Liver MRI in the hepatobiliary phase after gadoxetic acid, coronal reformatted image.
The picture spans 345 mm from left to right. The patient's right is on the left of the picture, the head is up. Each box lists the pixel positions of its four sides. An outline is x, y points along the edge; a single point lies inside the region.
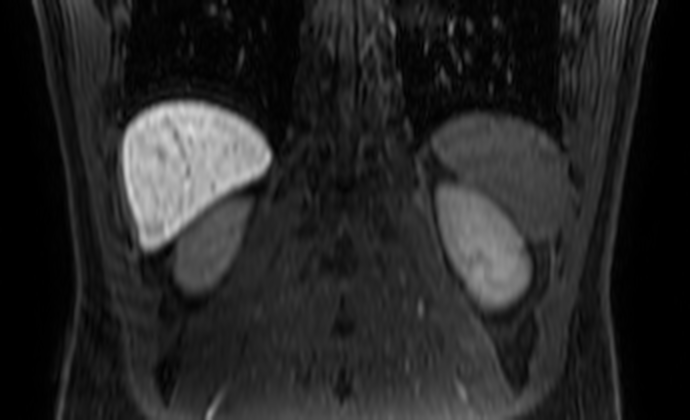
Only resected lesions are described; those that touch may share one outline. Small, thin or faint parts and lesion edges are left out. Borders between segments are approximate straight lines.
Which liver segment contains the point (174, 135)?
Couinaud segment VII.
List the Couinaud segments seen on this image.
Couinaud segments VI and VII.